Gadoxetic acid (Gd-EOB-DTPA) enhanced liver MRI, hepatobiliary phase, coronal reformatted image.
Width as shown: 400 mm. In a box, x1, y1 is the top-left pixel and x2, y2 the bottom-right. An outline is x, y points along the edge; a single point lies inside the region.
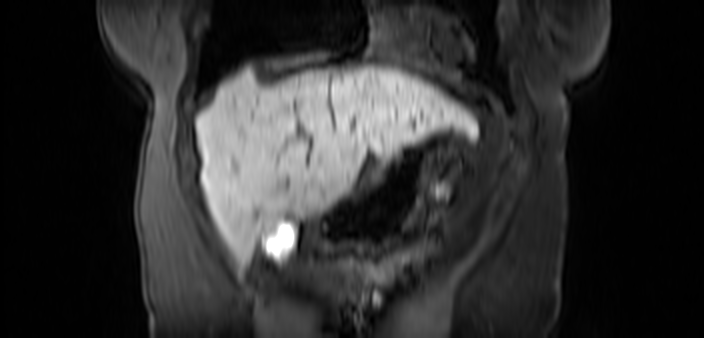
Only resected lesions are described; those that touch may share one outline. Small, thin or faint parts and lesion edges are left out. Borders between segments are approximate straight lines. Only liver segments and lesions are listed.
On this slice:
- Segment II (left lateral section, superior): outline 346,69 402,69 415,79 424,79 427,85 435,85 449,100 469,112 477,122 479,141 455,142 452,136 429,136 426,142 363,142 348,104
- Segment III (left lateral section, inferior): outline 368,143 425,143 425,146 411,147 408,152 399,152 397,157 391,157 382,168 375,168 376,159 370,157
- Segment IV (left medial section): outline 315,69 345,69 351,120 367,143 359,178 320,216 310,221 280,216 262,231 264,91 266,85
- Segment V (right anterior section, inferior): outline 204,180 261,180 261,231 253,233 251,252 244,263 236,262 230,244 224,241 222,233 216,230 216,223 210,220 212,207 208,204
- Segment VIII (right anterior section, superior): outline 241,69 250,69 257,75 259,83 265,85 261,112 261,179 201,179 202,154 196,122 200,112 212,104 212,96 222,88 224,80
No resected lesion lies on this slice.